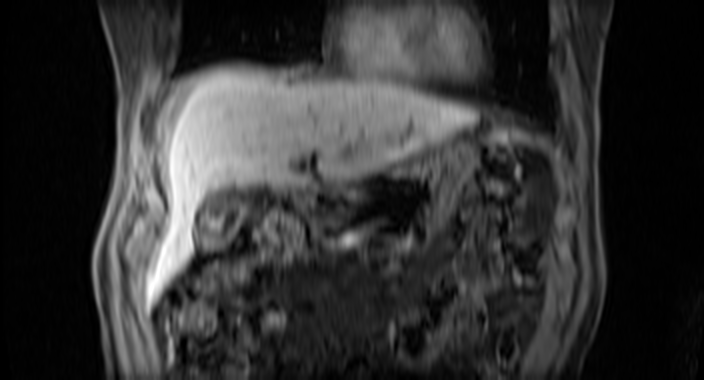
Hepatobiliary-phase MRI of the liver with Gd-EOB-DTPA, coronal reformatted image.
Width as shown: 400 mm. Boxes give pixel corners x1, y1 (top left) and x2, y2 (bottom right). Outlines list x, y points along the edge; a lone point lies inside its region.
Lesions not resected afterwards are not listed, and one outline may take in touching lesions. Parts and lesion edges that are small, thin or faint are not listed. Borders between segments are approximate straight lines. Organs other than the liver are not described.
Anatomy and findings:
- Couinaud segment II: outline 389,84 410,84 425,95 458,100 461,106 471,106 475,120 441,141 341,142 341,137 388,114
- Couinaud segment III: outline 323,142 427,143 427,146 409,152 406,157 397,157 394,163 386,163 374,173 365,173 363,178 322,178 318,172 320,154 314,149 320,148
- Couinaud segment IV: outline 212,69 261,69 286,84 327,84 329,79 357,84 359,79 384,79 387,114 339,141 323,141 301,157 297,167 305,178 300,184 225,184 220,138 180,125 196,80
- Couinaud segment V: outline 171,153 219,153 223,159 223,183 209,189 199,201 191,228 191,257 177,273 169,275 149,300 148,281 170,230
- Couinaud segment VIII: outline 179,121 181,127 188,127 191,132 206,132 209,137 218,137 219,152 172,152 172,138
This slice passes through no resected lesion.